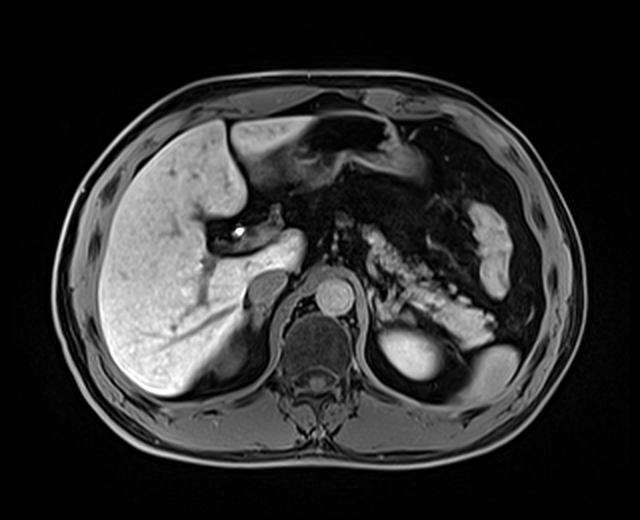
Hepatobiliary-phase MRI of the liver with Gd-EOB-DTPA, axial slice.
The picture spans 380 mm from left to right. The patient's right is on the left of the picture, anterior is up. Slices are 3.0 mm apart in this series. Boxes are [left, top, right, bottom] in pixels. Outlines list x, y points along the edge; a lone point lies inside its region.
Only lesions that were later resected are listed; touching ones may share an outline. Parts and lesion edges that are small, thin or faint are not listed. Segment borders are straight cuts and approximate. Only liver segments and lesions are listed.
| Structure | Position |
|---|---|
| segment I | [252, 232, 301, 273] |
| segment III | [232, 116, 311, 159] |
| segment IV | outline 216,120 225,126 227,149 245,186 243,205 229,215 204,211 144,169 174,138 |
| segment V | outline 142,168 201,208 197,219 203,230 206,254 218,262 228,258 251,258 255,275 243,293 100,319 98,290 112,220 124,192 |
| segment VI | outline 234,294 243,294 239,323 181,391 169,395 148,391 130,379 114,361 102,329 102,320 |
No lesion that was later resected is cut by this slice.